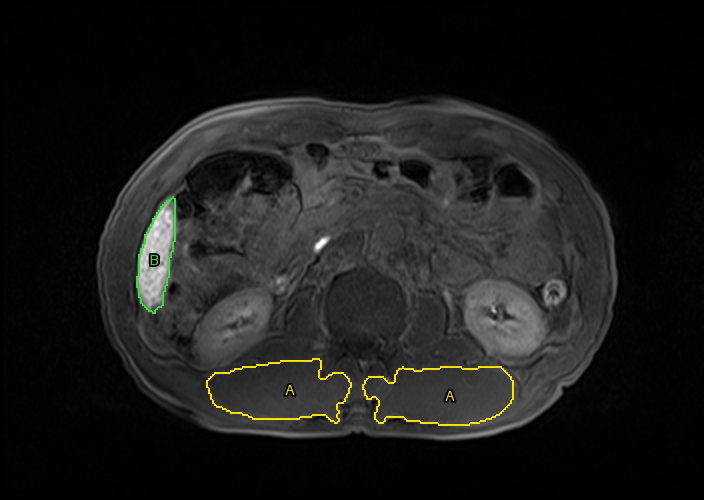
Gd-EOB-DTPA MRI, hepatobiliary phase, before liver resection, axial slice, with regions outlined and lettered.
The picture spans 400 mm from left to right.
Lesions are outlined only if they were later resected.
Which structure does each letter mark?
A: back muscle group (paraspinal)
B: liver